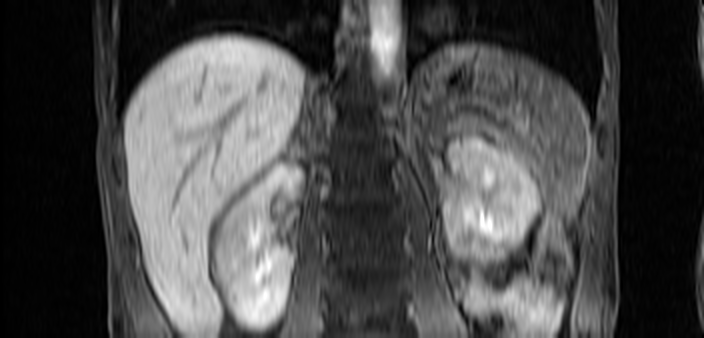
Preoperative liver MRI, hepatobiliary phase (gadoxetate), coronal reconstruction from the axial series.
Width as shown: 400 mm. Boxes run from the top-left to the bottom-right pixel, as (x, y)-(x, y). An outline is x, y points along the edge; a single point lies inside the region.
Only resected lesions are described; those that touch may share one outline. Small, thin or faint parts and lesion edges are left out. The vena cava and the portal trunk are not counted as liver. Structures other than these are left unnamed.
The liver is seen at (124, 32)-(305, 337). The spleen lies at outline (521, 63) (534, 63) (543, 74) (556, 79) (559, 85) (565, 85) (573, 96) (581, 112) (581, 130) (585, 133) (581, 138) (576, 173) (560, 172) (562, 165) (556, 162) (542, 122) (538, 120) (534, 101) (522, 83) (526, 75).
No lesion that was later resected is cut by this slice.